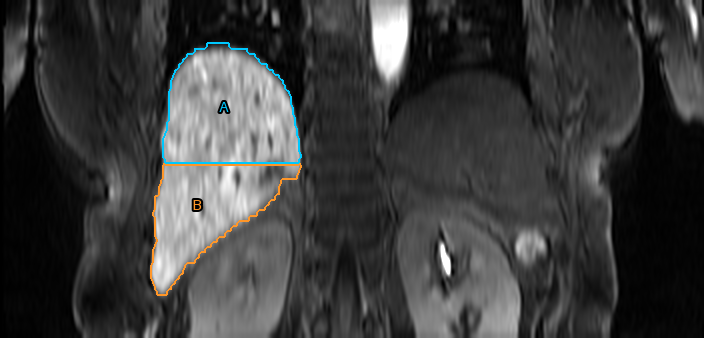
Hepatobiliary-phase MRI of the liver with Gd-EOB-DTPA, coronal reformatted image, with lettered outlines.
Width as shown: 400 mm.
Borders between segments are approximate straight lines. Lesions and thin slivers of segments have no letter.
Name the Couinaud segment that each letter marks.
A: segment 7
B: segment 6